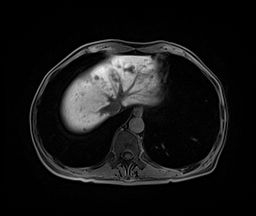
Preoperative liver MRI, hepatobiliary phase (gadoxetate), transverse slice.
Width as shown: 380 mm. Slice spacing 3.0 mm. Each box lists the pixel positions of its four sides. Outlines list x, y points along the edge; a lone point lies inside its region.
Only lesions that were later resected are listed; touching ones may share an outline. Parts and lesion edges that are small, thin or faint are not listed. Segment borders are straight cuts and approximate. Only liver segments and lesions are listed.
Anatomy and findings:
- Segment 2: (135, 78)
- Segment 4: (92, 80)
- Segment 7: (81, 125)
- Segment 8: (78, 103)